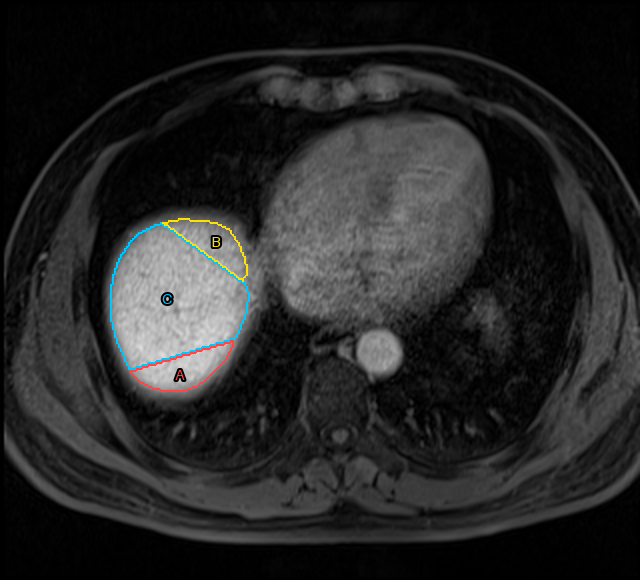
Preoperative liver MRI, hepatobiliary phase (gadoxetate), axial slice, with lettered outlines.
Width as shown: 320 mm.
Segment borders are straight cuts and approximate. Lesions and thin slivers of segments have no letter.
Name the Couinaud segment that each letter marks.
A: segment VII
B: segment IV
C: segment VIII